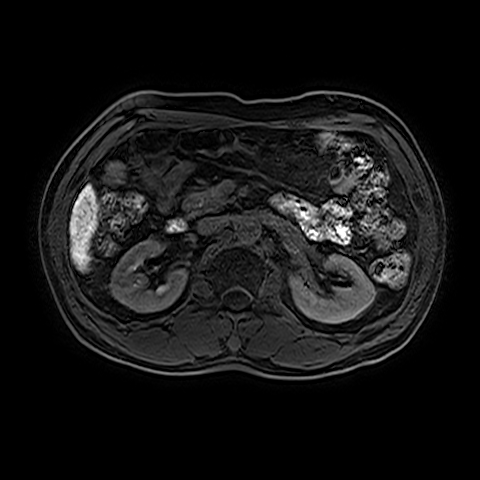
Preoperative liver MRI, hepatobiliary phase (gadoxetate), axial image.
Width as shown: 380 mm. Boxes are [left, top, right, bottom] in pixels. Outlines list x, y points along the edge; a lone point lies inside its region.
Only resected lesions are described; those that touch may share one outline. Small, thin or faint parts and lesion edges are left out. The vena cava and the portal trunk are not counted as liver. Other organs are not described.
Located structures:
- Liver: [70, 186, 96, 270]
- Right paraspinal musculature: [129, 309, 231, 359]
- Left paraspinal musculature: [239, 314, 345, 366]